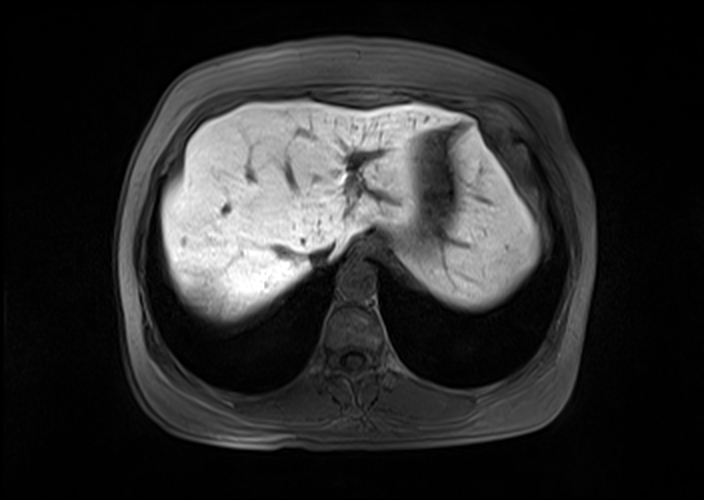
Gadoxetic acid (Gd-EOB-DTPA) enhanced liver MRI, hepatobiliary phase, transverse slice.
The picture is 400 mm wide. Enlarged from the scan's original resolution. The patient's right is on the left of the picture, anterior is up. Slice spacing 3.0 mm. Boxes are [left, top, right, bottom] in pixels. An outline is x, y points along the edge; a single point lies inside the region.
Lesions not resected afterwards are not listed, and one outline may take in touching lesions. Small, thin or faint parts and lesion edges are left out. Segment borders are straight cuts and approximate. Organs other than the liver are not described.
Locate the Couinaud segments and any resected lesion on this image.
S1: outline 338,230 351,230 353,232 353,237 343,248 343,251 340,251 337,255 332,255 332,250 334,249 334,240 338,235. S2 occupies outline 398,104 429,104 475,120 531,212 537,261 493,301 446,299 400,259 400,252 441,238 456,217 453,131 428,133 415,146 419,205 409,223 352,231 362,193 362,116. S4 lies at outline 252,104 315,104 338,112 363,114 359,151 347,156 341,170 341,187 353,200 351,229 338,229 335,239 324,243. S7 is seen at outline 160,212 299,256 307,260 309,267 271,299 235,317 218,317 212,321 186,307 184,294 172,279 160,237. S8 is seen at outline 244,106 251,106 325,244 321,249 310,251 305,259 158,211 164,182 180,167 186,144 194,132 206,122. The hepatic lesion occupies outline 196,282 213,282 225,294 225,309 215,321 188,309 184,303 186,290, located in S7, longest diameter 25 mm here, hypointense to the surrounding liver.